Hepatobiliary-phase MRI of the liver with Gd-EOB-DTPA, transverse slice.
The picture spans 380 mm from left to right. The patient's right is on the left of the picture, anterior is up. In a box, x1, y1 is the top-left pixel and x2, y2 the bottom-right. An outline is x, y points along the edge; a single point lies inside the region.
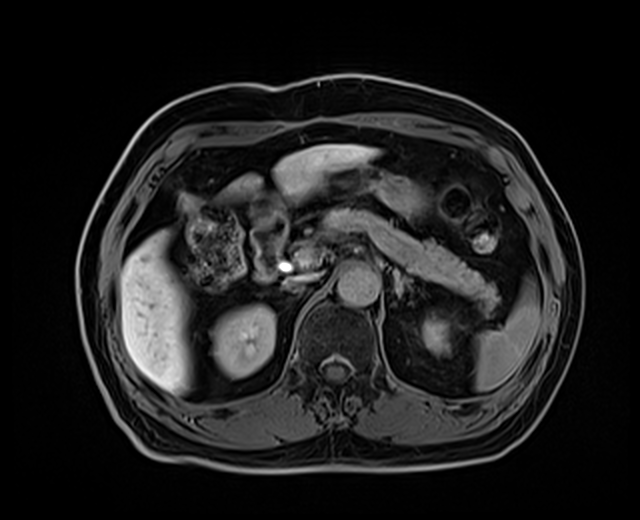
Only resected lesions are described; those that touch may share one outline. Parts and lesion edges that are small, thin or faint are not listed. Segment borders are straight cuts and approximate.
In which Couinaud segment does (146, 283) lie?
S5.
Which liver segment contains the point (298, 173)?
S3.
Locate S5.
Outline 158,232 167,234 163,261 169,270 173,285 181,296 181,301 122,311 124,266 128,258.
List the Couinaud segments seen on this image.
S3, S4, S5 and S6.